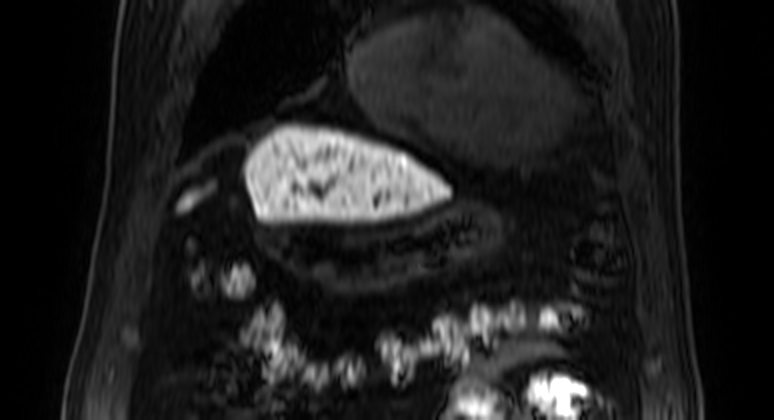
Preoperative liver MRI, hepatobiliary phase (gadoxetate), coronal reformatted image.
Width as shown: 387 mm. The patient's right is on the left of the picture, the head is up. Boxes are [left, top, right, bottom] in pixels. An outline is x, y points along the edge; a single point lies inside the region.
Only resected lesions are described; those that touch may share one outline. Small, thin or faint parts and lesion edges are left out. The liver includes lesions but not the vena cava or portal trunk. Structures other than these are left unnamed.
{"liver": "[246, 121, 451, 223]"}
This slice passes through no resected lesion.